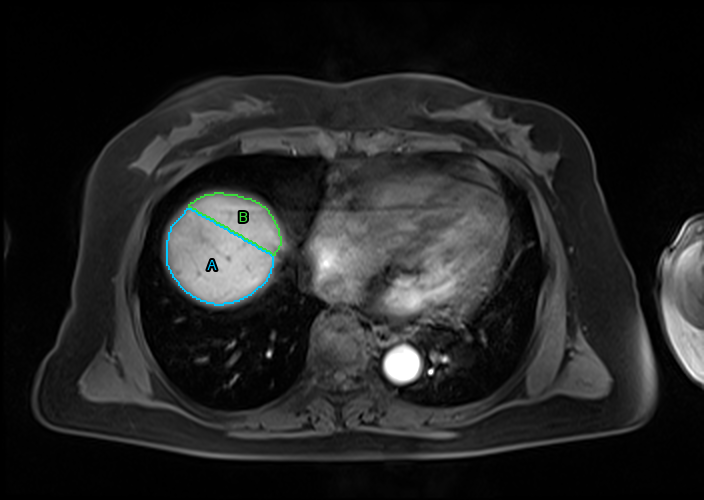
Gd-EOB-DTPA MRI, hepatobiliary phase, before liver resection, axial slice, with regions outlined and lettered.
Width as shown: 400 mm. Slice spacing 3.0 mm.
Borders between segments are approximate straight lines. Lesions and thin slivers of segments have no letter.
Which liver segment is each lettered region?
A: S8
B: S4